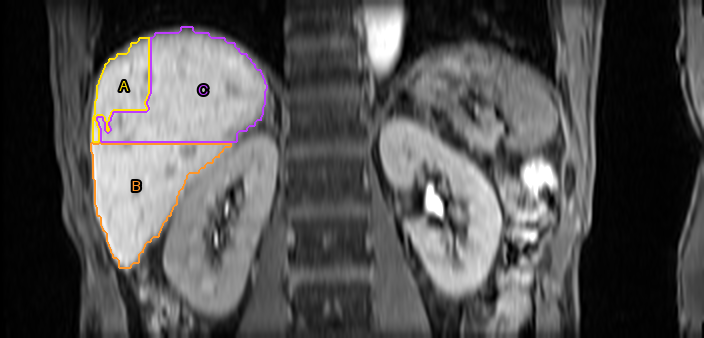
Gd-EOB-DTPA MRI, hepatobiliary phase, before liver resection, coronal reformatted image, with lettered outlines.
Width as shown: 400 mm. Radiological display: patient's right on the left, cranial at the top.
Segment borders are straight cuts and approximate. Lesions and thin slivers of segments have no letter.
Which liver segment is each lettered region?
A: S8
B: S6
C: S7